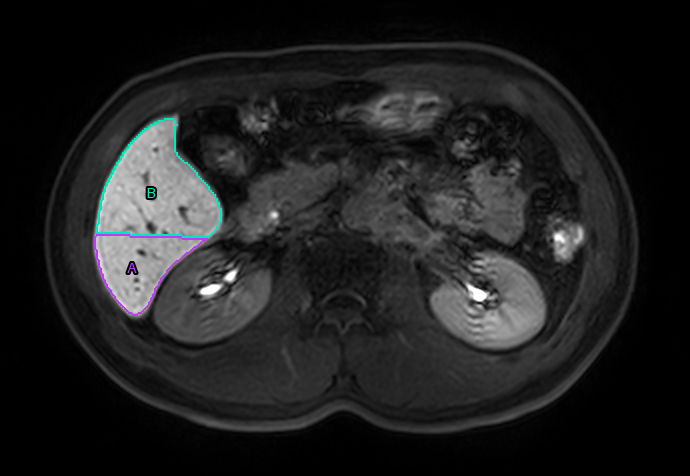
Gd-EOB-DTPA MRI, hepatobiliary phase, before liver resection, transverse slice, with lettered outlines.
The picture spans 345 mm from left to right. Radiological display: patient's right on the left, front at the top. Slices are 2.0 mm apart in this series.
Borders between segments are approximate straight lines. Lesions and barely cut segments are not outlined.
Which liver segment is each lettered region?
A: segment VI
B: segment V